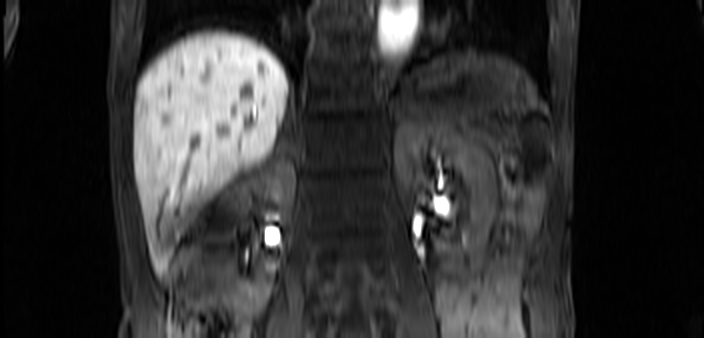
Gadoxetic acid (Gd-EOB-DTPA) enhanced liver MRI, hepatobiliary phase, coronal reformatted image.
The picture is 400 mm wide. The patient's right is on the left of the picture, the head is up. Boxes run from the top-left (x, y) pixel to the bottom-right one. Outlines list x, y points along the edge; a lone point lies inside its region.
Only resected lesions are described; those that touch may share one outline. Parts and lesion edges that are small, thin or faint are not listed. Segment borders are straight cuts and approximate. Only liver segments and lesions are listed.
On this slice:
- Segment V (right anterior section, inferior): outline 134,127 139,127 141,132 150,132 153,137 168,137 169,141 162,142 160,147 137,147 134,152 and outline 135,163 140,164 143,169 158,169 159,170 159,178 158,179 148,179 146,184 139,184 134,172
- Segment VI (right posterior section, inferior): outline 140,127 277,127 275,146 262,163 237,168 217,194 193,196 201,202 199,220 185,228 162,279 154,273 136,188 158,180 160,170 143,168 134,153 160,148 170,138
- Segment VII (right posterior section, superior): (134, 32) to (287, 126)